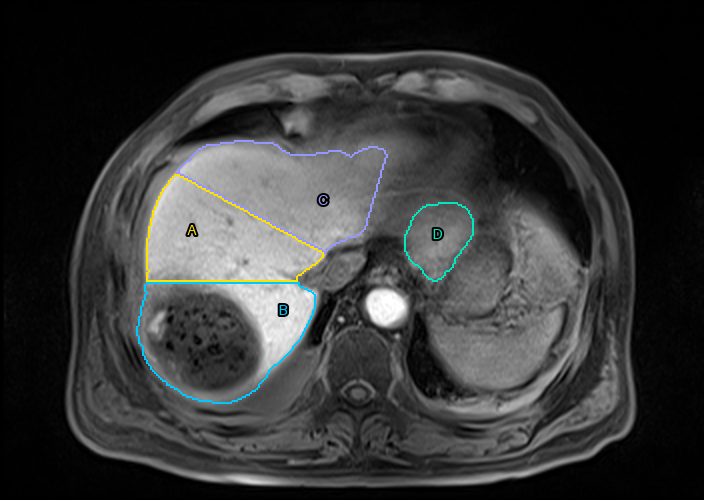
Preoperative liver MRI, hepatobiliary phase (gadoxetate), transverse slice, with lettered outlines.
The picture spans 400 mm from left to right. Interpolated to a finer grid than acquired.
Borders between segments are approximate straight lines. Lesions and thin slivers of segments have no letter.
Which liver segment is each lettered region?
A: Couinaud segment VIII
B: Couinaud segment VII
C: Couinaud segment IV
D: Couinaud segment II